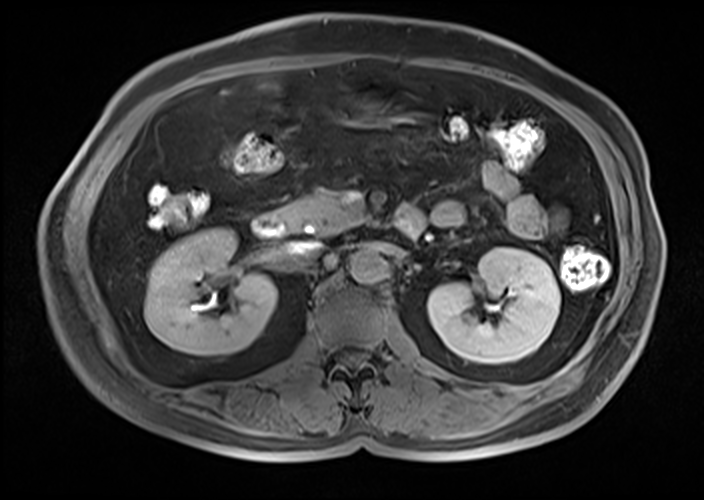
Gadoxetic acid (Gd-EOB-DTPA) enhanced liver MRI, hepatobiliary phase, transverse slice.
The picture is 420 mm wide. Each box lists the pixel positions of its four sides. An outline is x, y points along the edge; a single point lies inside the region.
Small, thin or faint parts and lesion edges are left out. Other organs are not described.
{"right paraspinal muscle group": "outline (312, 370) (321, 374) (324, 386) (339, 382) (349, 390) (349, 397) (341, 404) (341, 423) (333, 433) (302, 431) (295, 437) (252, 435) (234, 427) (220, 411) (224, 398) (234, 392) (253, 390) (269, 394) (278, 386)", "left paraspinal muscle group": "outline (390, 370) (433, 380) (448, 392) (456, 388) (485, 390) (498, 398) (505, 398) (511, 407) (493, 421) (443, 437) (382, 431) (372, 423) (372, 408) (362, 397) (362, 388) (366, 382) (387, 384) (386, 374)"}